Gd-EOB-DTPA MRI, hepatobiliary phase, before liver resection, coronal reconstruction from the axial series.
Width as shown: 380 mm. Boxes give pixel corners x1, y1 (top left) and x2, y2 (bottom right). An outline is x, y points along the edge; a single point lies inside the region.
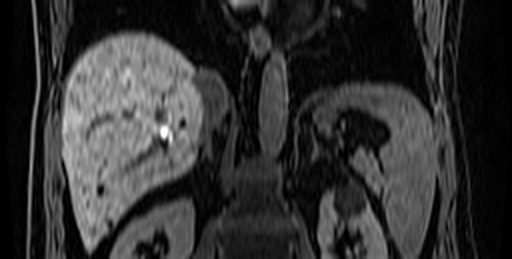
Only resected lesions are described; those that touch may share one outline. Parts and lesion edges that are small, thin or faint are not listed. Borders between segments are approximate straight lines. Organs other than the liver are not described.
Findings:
- Couinaud segment V: outline 64,121 154,121 156,125 161,125 163,121 201,121 201,128 195,146 195,156 189,168 141,193 119,215 117,221 107,227 93,249 87,250 76,221 68,171 62,152
- Couinaud segment VIII: outline 115,32 152,32 160,40 166,40 189,61 195,74 195,83 203,98 201,120 64,120 66,90 76,61 84,55 86,49 96,45 99,40 105,40 107,36 113,36
No resected lesion lies on this slice.